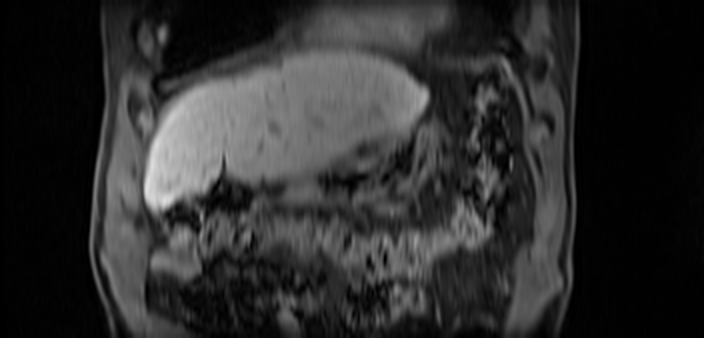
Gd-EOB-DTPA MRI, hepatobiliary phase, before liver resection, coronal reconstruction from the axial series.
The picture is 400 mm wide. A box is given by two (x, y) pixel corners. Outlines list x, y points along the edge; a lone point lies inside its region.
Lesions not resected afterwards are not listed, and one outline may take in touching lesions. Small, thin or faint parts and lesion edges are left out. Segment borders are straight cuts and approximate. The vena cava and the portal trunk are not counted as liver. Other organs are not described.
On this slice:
- Liver: outline (310, 48) (353, 48) (390, 58) (419, 85) (427, 85) (425, 109) (409, 122) (408, 131) (373, 131) (348, 152) (333, 152) (300, 173) (229, 179) (223, 163) (221, 178) (207, 194) (187, 194) (174, 205) (146, 204) (144, 170) (167, 100) (225, 74) (272, 69) (287, 53)